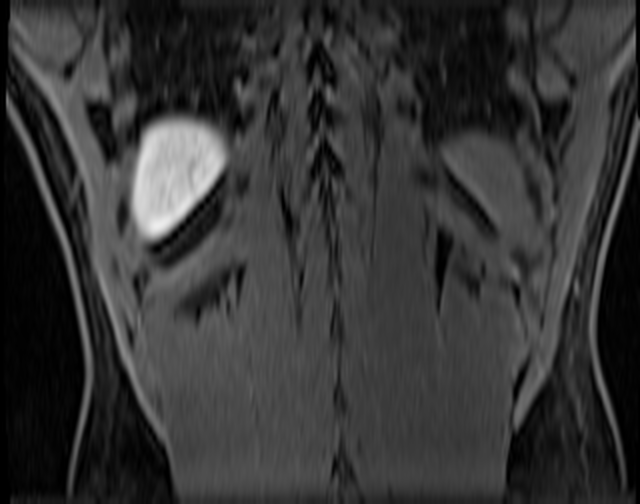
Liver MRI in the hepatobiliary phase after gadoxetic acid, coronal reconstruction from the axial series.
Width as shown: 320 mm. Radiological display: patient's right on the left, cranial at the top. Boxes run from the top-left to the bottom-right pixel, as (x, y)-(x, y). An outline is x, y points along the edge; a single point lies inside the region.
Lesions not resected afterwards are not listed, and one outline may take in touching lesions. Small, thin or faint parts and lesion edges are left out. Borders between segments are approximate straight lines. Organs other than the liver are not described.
Segment 6 occupies (134, 189)-(205, 237). Segment 7 occupies (134, 119)-(223, 188).